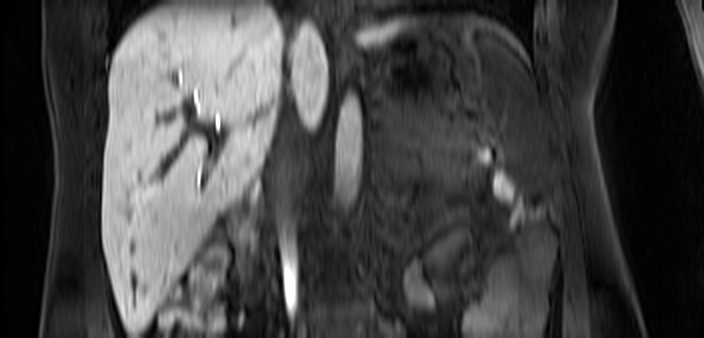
Hepatobiliary-phase MRI of the liver with Gd-EOB-DTPA, coronal reformat.
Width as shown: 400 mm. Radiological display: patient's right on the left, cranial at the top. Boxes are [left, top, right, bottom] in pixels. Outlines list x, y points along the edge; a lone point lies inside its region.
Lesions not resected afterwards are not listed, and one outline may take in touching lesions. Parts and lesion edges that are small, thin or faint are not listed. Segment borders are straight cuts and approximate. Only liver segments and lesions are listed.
Couinaud segment I lies at [290, 26, 327, 131]. Couinaud segment II occupies outline 399,16 403,21 408,21 409,25 405,25 402,31 397,31 388,41 381,41 378,47 365,47 364,43 358,40 367,26 377,26 379,21 396,21. Couinaud segment V occupies [102, 127, 271, 337]. Couinaud segment VIII is seen at [108, 0, 281, 126].
This slice passes through no resected lesion.